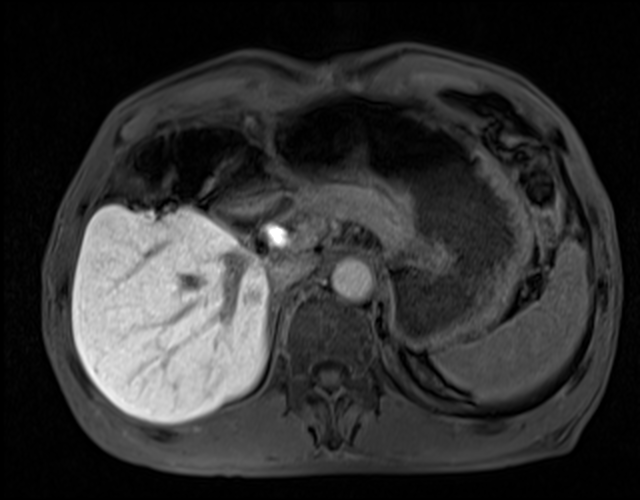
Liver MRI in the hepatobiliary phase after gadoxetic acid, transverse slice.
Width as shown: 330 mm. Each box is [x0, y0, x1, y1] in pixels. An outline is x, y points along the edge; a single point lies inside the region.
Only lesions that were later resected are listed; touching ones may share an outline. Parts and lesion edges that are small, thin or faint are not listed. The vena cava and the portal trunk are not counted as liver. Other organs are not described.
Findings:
- Liver: [72, 200, 269, 423]
- Spleen: outline 566,240 571,240 583,256 587,305 577,339 549,373 521,391 484,395 452,381 434,365 434,354 464,344 477,344 539,304 550,287 558,252
This slice passes through no resected lesion.